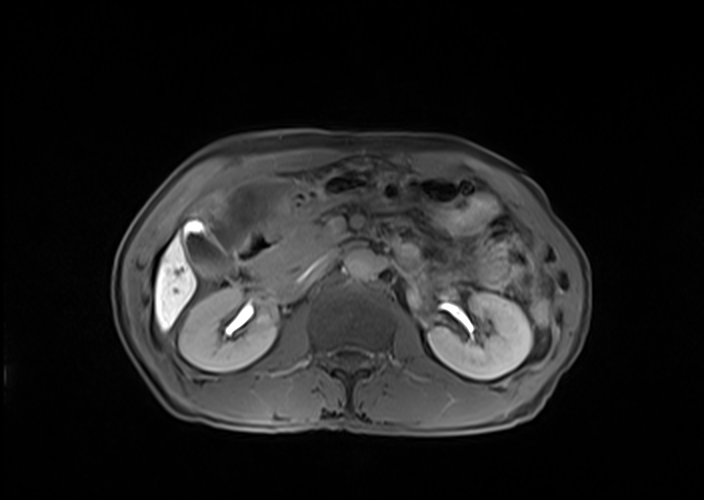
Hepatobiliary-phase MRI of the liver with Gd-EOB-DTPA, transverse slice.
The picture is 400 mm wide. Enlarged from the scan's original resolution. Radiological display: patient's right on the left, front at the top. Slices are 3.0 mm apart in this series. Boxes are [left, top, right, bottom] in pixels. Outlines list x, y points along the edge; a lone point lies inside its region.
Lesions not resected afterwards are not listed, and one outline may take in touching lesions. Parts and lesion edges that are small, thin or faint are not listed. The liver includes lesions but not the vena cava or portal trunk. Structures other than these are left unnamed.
{"liver": "box [156, 236, 197, 335] and point (238, 209)", "right paraspinal muscle group": "[198, 372, 343, 419]", "left paraspinal muscle group": "[354, 376, 503, 423]"}
No lesion that was later resected is cut by this slice.